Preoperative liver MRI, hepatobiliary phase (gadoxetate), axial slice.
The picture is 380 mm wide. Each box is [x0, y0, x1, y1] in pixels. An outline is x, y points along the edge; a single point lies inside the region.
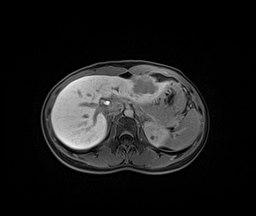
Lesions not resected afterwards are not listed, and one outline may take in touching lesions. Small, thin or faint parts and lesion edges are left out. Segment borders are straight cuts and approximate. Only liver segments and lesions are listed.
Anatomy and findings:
- Couinaud segment III: [118, 75, 165, 100]
- Couinaud segment IV: outline 95,75 119,77 117,86 114,88 115,91 108,96 100,97 84,78 84,77
- Couinaud segment V: outline 83,77 92,90 99,97 97,103 91,104 95,109 94,114 53,116 52,110 60,92 71,82
- Couinaud segment VI: [51, 115, 106, 148]
- Lesion: [131, 75, 158, 95]; located in Couinaud segment III; longest diameter 43 mm here